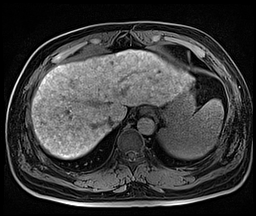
Gadoxetic acid (Gd-EOB-DTPA) enhanced liver MRI, hepatobiliary phase, axial image.
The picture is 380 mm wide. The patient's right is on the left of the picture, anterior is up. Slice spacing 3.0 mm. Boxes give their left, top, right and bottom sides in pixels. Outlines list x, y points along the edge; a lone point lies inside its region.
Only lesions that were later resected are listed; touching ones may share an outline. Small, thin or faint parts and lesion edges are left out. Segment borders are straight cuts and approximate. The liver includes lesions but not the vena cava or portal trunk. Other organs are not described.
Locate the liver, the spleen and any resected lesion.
The liver occupies left=32, top=50, right=192, bottom=158. The spleen occupies left=159, top=99, right=222, bottom=157. The hepatic lesion is seen at left=153, top=79, right=158, bottom=83, located in segment II, longest diameter 9 mm here.